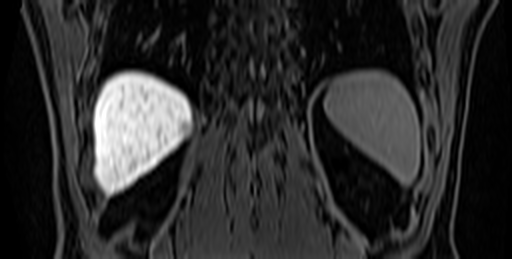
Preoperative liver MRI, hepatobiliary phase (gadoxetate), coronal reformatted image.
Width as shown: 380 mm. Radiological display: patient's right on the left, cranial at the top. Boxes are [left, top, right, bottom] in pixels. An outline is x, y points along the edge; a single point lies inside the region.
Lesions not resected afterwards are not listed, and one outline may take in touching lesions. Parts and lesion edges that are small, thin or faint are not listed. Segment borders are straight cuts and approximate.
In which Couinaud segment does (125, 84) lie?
Segment VII (right posterior section, superior).
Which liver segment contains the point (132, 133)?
Segment VI (right posterior section, inferior).
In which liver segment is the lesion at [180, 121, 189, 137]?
Segment VI.
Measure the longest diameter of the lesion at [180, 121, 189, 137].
About 13 mm.
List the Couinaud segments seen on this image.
Segments VI and VII.
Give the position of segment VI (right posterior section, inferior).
Outline 100,97 184,97 189,106 189,136 182,137 174,149 170,149 150,169 135,177 117,193 106,193 94,172 94,114.